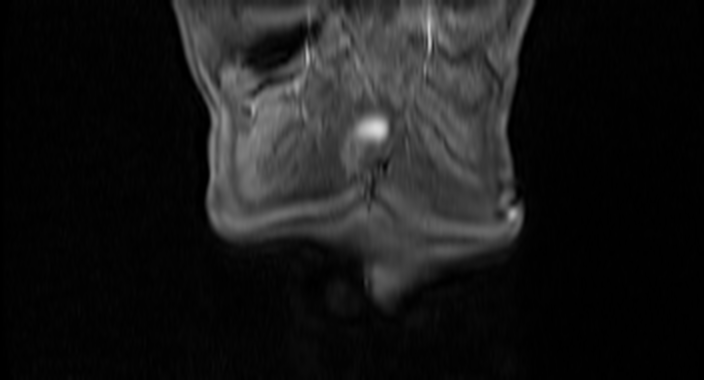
Hepatobiliary-phase MRI of the liver with Gd-EOB-DTPA, coronal reconstruction from the axial series.
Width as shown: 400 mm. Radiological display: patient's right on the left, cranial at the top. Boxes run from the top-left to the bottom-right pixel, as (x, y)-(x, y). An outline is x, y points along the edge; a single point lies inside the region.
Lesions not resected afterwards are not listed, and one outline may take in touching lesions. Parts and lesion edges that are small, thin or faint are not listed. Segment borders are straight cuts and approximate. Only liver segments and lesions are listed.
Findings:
- Segment II: (373, 129)
No lesion that was later resected is cut by this slice.